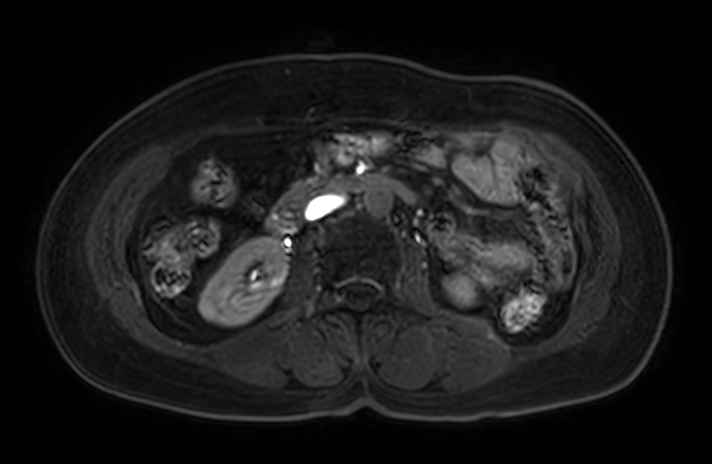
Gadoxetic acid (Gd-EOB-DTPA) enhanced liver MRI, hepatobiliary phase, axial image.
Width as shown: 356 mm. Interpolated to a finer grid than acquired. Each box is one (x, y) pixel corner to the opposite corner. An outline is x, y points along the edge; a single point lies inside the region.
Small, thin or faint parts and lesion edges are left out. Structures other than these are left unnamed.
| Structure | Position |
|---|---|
| right back muscle group (paraspinal) | (218, 326) to (353, 387) |
| left back muscle group (paraspinal) | (378, 326) to (513, 391) |